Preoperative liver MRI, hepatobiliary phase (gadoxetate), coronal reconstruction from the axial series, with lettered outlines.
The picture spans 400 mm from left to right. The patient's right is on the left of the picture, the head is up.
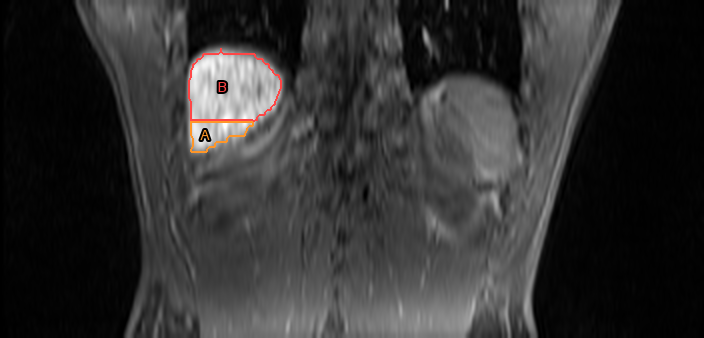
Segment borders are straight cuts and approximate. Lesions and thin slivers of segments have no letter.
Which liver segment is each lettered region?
A: segment VI (right posterior section, inferior)
B: segment VII (right posterior section, superior)